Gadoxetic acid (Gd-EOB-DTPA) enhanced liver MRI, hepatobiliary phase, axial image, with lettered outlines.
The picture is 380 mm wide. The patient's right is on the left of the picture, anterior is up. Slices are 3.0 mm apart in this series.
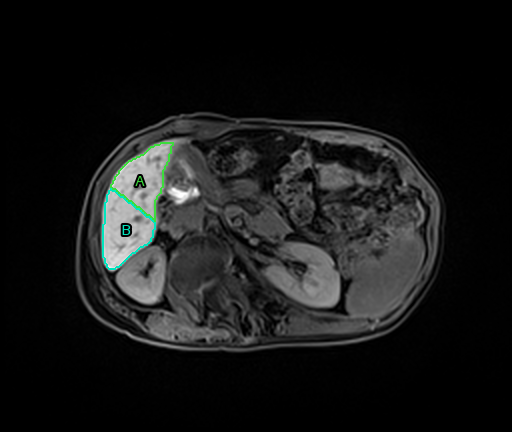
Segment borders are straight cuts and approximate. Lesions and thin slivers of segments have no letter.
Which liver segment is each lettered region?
A: S5
B: S6